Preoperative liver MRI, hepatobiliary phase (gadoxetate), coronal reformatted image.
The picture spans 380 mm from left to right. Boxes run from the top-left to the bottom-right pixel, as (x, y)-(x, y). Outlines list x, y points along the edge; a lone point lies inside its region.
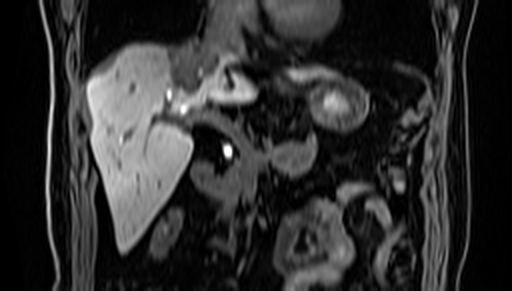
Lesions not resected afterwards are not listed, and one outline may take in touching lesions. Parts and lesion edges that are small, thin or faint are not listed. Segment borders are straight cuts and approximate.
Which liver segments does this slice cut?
Segments 1, 2, 4, 5 and 8.
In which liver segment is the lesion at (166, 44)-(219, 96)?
Segment 8.
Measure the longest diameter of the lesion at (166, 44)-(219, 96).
About 44 mm.
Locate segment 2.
Outline (304, 65) (323, 65) (325, 69) (331, 69) (331, 71) (333, 73) (337, 73) (337, 75) (314, 76) (312, 80) (293, 80) (290, 75) (290, 69) (302, 69).
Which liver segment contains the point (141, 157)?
Segment 5.
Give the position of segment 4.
Outline (208, 49) (229, 49) (231, 63) (224, 72) (220, 72) (215, 77) (211, 86) (211, 96) (208, 100) (204, 100) (202, 86) (204, 73) (208, 71) (208, 61) (210, 59).
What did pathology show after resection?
Intrahepatic cholangiocarcinoma.